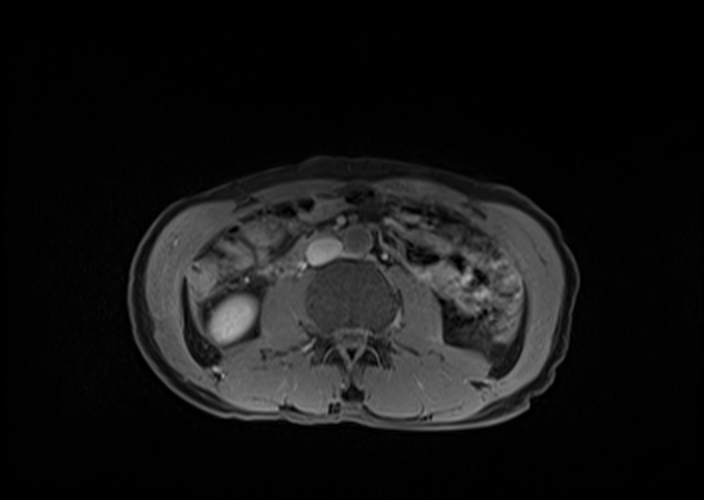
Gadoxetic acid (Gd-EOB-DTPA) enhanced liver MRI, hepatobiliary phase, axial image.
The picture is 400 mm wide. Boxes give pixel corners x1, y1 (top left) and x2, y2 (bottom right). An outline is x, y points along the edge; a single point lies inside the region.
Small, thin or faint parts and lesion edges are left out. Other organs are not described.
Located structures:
- Right paraspinal muscle group (erector spinae): x1=220 y1=360 x2=341 y2=411
- Left paraspinal muscle group (erector spinae): x1=360 y1=352 x2=479 y2=415